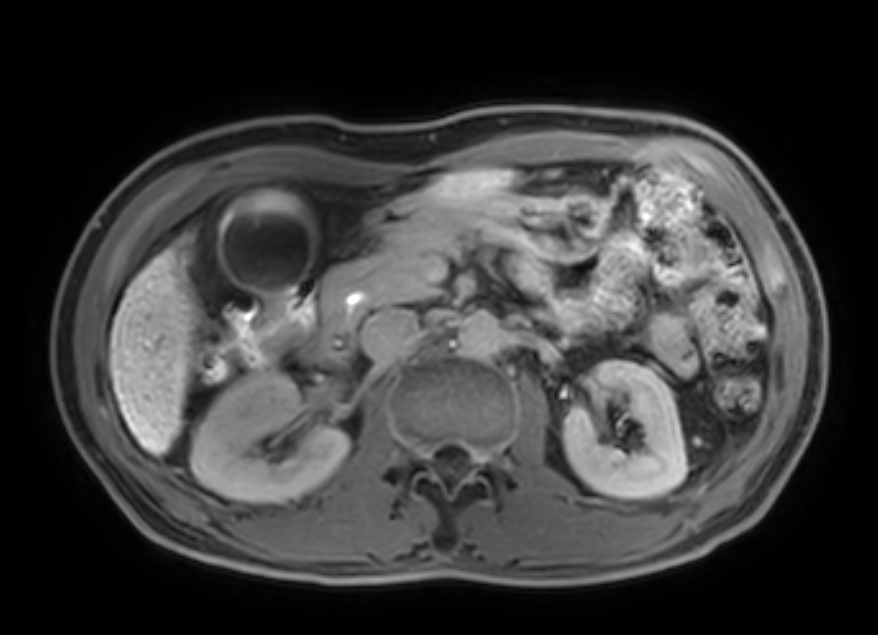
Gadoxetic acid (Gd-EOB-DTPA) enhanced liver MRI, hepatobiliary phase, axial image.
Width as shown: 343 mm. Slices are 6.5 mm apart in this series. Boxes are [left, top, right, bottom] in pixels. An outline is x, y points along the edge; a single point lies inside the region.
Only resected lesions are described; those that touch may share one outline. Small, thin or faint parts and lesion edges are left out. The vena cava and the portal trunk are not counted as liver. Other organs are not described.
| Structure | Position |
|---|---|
| liver | box [111, 236, 200, 453] and point (465, 185) |
| right paraspinal muscle group | [237, 469, 437, 557] |
| left paraspinal muscle group | (528, 524) |
No resected lesion lies on this slice.